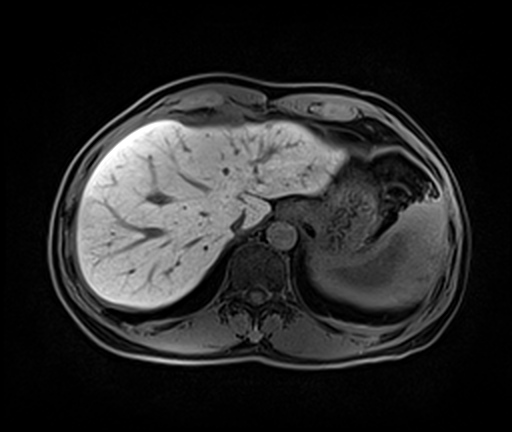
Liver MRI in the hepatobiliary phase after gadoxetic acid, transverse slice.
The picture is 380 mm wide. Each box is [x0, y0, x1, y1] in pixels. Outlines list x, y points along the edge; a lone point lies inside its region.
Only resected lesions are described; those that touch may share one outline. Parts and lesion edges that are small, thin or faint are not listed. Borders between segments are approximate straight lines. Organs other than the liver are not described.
Anatomy and findings:
- Segment I: outline 246,194 253,194 266,202 271,202 271,207 253,227 242,229 242,226 234,223 232,219 232,208 234,202
- Segment II: outline 274,120 299,122 330,148 343,148 351,155 339,164 321,193 280,193 269,201 259,195 246,193 234,201 224,126 229,128 244,124 267,124
- Segment IV: outline 152,120 175,120 192,128 210,124 223,126 233,198 231,209 122,135
- Segment VII: outline 184,232 229,232 231,239 215,256 197,285 169,305 158,305 151,309 128,309 113,303 104,303 92,291 76,259 76,236
- Segment VIII: outline 118,136 127,138 184,180 231,210 233,225 229,231 78,235 78,198 82,195 86,182 98,162 118,143
No resected lesion lies on this slice.